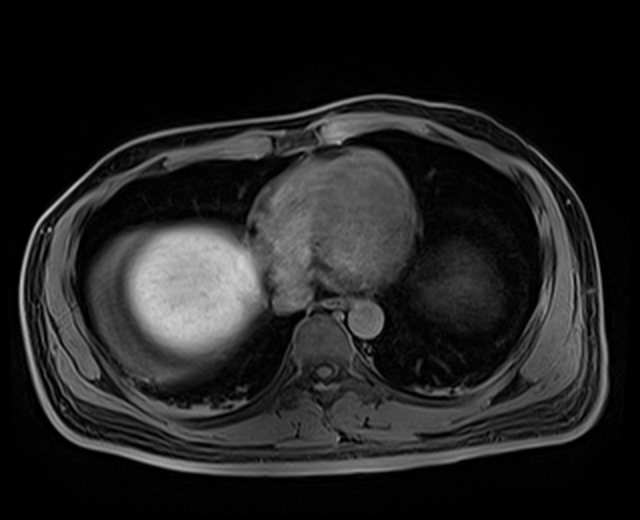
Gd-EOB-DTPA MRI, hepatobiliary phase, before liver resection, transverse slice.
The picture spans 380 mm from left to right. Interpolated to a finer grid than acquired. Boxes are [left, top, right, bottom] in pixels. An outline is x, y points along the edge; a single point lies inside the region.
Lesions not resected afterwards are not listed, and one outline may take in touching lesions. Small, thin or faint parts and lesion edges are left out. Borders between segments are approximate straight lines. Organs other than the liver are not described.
{"segment 4": "outline 182,228 207,228 229,238 249,256 255,279 248,279 245,275 226,267 223,263 208,257 205,253 166,233 172,230 181,230", "segment 7": "outline 212,326 239,327 229,337 222,339 219,343 216,343 207,349 200,349 199,351 184,351 183,349 176,349 171,345 166,345 152,333 159,332 160,330 211,328", "segment 8": "outline 164,232 255,282 253,301 239,325 150,331 140,321 130,297 130,272 136,258"}
This slice passes through no resected lesion.